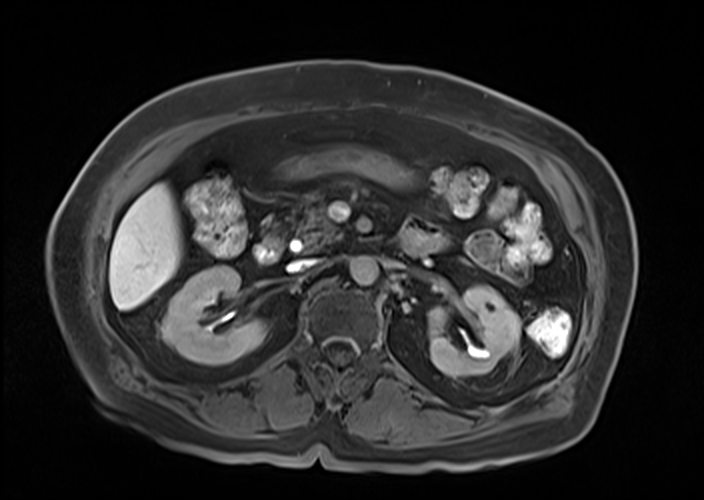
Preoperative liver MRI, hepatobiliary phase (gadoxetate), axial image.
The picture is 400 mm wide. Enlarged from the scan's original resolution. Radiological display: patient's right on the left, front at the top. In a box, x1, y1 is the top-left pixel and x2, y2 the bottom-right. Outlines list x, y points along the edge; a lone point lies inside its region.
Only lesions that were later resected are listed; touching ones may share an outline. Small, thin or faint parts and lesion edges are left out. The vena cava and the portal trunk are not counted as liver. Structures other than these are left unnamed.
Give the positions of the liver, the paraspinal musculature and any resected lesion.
The liver lies at x1=110 y1=178 x2=183 y2=309. The right paraspinal musculature occupies x1=200 y1=368 x2=325 y2=433. Left paraspinal musculature: x1=340 y1=378 x2=473 y2=447.